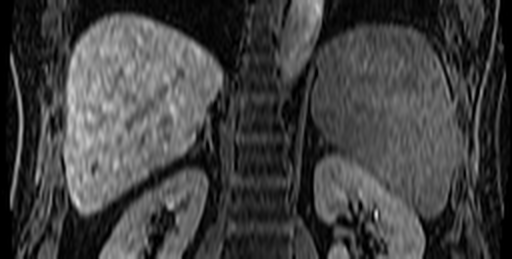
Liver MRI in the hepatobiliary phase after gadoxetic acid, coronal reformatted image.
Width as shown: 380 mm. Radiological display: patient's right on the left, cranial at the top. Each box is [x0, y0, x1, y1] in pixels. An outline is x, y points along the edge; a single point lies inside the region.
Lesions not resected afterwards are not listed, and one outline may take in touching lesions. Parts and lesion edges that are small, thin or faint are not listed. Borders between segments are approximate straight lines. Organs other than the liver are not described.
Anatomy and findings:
- Segment 5: outline 68,97 105,97 107,116 101,144 113,146 113,152 117,154 113,160 121,163 121,170 141,175 129,185 119,185 117,189 121,193 93,213 80,213 68,184 64,156 68,136
- Segment 6: outline 106,97 211,99 185,152 158,169 151,169 146,177 130,185 142,175 121,169 122,163 114,160 118,156 114,146 102,144 108,116
- Segment 7: [82, 12, 221, 96]
- Segment 8: outline 82,37 87,43 81,47 91,49 95,53 95,59 101,61 97,69 99,79 93,82 101,96 68,96 70,65
No resected lesion lies on this slice.